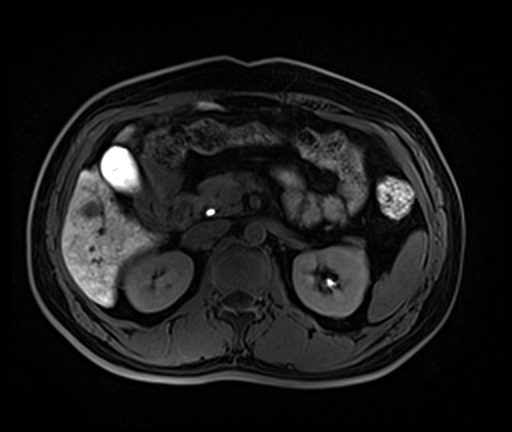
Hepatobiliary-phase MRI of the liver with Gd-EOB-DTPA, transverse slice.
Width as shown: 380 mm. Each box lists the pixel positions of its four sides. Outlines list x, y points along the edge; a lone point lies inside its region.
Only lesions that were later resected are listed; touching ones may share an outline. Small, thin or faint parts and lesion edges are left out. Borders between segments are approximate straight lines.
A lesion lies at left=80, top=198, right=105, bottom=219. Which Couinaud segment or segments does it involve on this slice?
Segment V.
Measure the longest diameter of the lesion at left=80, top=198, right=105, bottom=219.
About 19 mm.
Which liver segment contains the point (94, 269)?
Segment VI.
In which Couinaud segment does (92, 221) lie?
Segment V.
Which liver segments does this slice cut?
Segments V and VI.
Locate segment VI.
Outline (132, 244) (149, 245) (140, 247) (117, 266) (113, 280) (113, 301) (109, 305) (102, 305) (84, 293) (72, 277) (62, 253) (62, 250) (70, 248).